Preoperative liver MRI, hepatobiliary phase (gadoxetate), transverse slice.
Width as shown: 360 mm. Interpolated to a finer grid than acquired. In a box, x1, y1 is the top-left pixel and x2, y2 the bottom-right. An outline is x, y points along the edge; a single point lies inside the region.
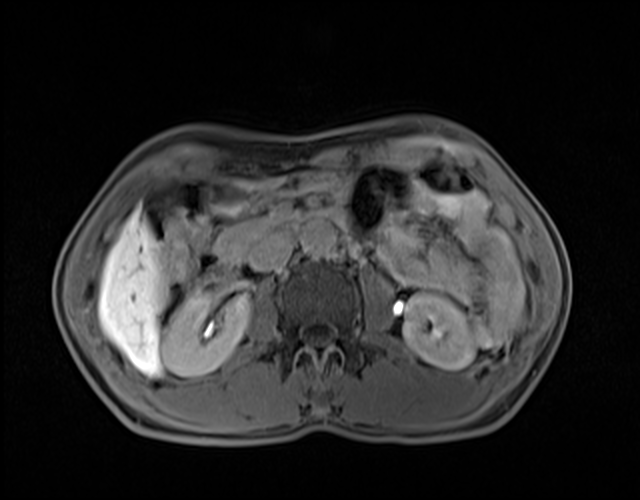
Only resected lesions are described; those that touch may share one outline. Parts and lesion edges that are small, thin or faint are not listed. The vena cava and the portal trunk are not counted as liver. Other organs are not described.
Liver: outline 136,202 143,208 145,223 167,278 167,307 159,318 161,379 142,375 98,327 98,280 102,264. The right paraspinal muscle group (erector spinae) lies at outline 258,364 277,366 282,380 298,368 309,376 307,403 299,410 297,421 224,429 174,415 160,403 160,392 164,388 227,380. The left paraspinal muscle group (erector spinae) occupies outline 380,360 399,364 416,374 471,380 477,388 477,397 461,413 421,427 346,419 342,408 334,403 334,392 328,387 332,368 339,366 348,376 361,378 368,366.
No resected lesion lies on this slice.